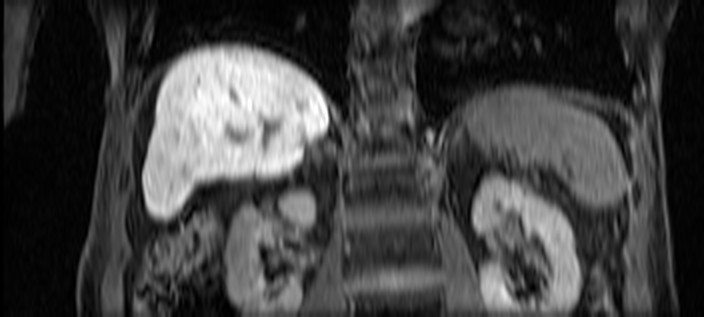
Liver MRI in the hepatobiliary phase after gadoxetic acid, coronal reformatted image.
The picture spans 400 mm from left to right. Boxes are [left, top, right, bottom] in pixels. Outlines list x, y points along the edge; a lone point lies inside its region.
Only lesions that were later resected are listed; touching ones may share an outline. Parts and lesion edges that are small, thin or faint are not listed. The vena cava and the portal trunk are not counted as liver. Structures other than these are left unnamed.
{"liver": "[142, 42, 327, 216]", "spleen": "outline 499,90 548,95 603,122 617,154 615,199 593,205 574,188 572,170 564,163 481,142 472,130 474,112 485,95"}
No resected lesion lies on this slice.